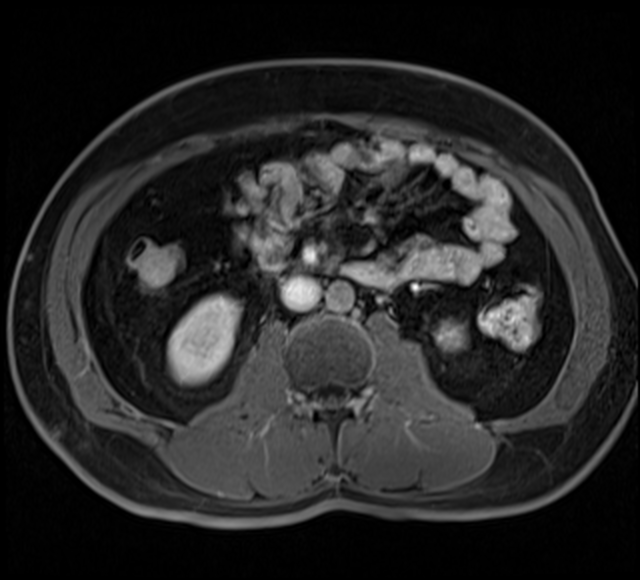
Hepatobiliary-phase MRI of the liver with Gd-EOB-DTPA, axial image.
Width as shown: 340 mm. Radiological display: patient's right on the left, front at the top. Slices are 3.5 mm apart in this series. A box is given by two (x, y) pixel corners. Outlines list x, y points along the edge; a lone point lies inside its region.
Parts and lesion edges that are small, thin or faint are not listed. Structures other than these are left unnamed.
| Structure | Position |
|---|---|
| right paraspinal musculature | (168, 420)-(327, 499) |
| left paraspinal musculature | (344, 420)-(493, 489) |